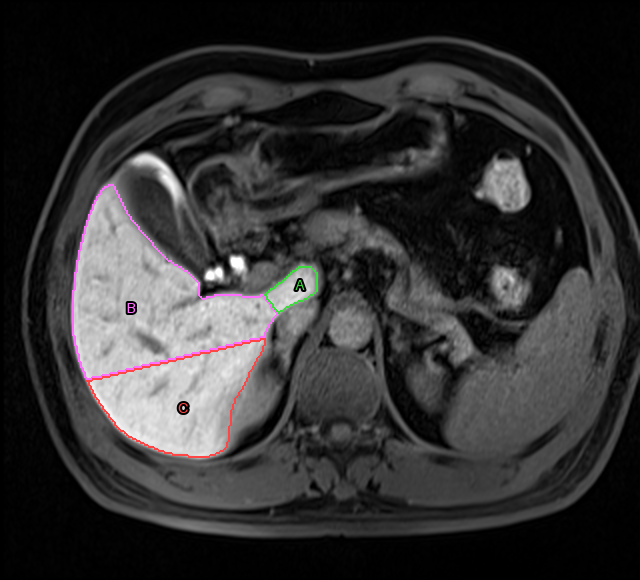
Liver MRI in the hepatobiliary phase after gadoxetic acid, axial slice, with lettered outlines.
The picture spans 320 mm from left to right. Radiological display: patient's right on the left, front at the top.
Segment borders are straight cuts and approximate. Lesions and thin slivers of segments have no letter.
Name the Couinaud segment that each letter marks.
A: segment I (caudate lobe)
B: segment V (right anterior section, inferior)
C: segment VI (right posterior section, inferior)